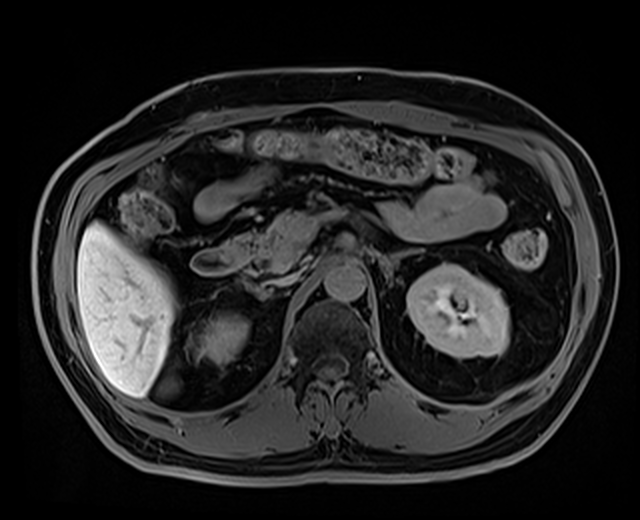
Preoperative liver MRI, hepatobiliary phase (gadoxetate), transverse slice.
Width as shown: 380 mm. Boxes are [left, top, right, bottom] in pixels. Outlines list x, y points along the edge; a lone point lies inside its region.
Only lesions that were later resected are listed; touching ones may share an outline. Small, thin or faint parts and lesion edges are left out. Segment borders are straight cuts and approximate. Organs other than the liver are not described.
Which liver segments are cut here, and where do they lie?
Segment V (right anterior section, inferior) lies at outline 94,224 107,230 124,250 145,262 167,284 173,312 171,321 90,345 78,301 78,252 86,230. Segment VI (right posterior section, inferior) occupies outline 168,322 171,323 167,347 147,391 143,395 130,395 118,389 102,371 90,346.
No resected lesion lies on this slice.